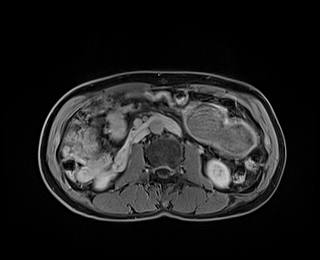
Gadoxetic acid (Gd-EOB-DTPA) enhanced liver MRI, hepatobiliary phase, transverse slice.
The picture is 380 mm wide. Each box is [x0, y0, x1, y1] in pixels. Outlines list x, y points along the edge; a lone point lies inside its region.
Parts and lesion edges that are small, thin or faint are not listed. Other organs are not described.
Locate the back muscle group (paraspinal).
Right back muscle group (paraspinal): outline 134,185 142,185 148,189 159,189 160,199 155,204 155,209 136,211 133,208 131,208 125,213 108,212 98,208 94,204 93,200 98,195 105,193 119,194 124,189. Left back muscle group (paraspinal): outline 185,186 203,190 206,193 225,194 228,198 228,202 220,209 213,211 199,213 197,213 195,210 191,212 176,211 173,209 173,206 168,199 168,189 173,188 176,192 180,193.